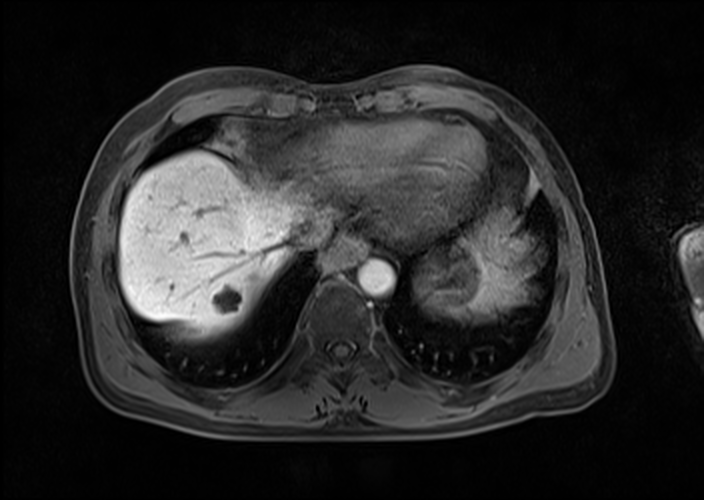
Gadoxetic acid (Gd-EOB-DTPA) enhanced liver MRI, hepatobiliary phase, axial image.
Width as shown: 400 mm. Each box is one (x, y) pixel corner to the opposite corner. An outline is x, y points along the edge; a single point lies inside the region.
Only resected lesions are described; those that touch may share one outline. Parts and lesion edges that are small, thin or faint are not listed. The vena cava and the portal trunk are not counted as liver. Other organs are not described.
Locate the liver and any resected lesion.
The liver occupies outline 190,150 205,150 217,156 235,170 238,180 258,190 279,190 299,198 309,214 305,223 296,225 289,232 289,239 283,244 287,257 275,268 255,303 245,310 239,321 217,333 196,333 175,321 140,315 128,305 120,279 120,224 130,190 146,170.
No resected lesion lies on this slice.